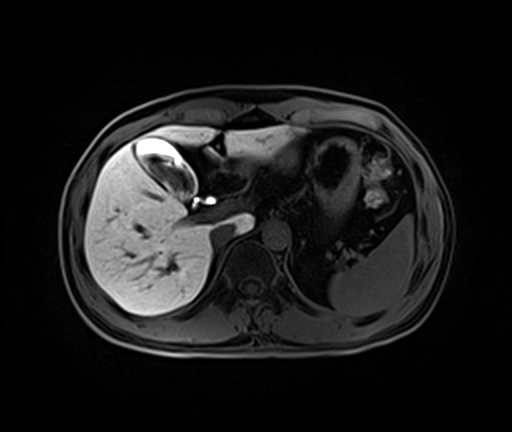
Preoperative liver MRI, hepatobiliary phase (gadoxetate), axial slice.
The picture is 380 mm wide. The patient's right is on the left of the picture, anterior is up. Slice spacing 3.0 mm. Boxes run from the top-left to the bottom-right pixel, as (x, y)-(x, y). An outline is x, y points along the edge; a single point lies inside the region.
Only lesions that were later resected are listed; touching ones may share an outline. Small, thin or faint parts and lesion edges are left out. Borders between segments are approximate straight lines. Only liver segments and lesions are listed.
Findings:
- Segment 1: outline (244, 212) (255, 216) (255, 225) (250, 227) (245, 233) (236, 235) (236, 232) (234, 231) (234, 228) (236, 227) (235, 223) (230, 223) (229, 225) (220, 223) (232, 214) (243, 214)
- Segment 3: outline (284, 124) (303, 126) (309, 130) (309, 133) (284, 143) (273, 152) (271, 159) (265, 163) (262, 163) (255, 155) (232, 155) (231, 157) (228, 155) (224, 136) (222, 135) (224, 130) (259, 130) (268, 126) (283, 126) and outline (288, 146) (293, 146) (297, 152) (297, 165) (291, 171) (282, 171) (276, 163) (276, 156)
- Segment 4: outline (160, 126) (211, 126) (217, 129) (213, 139) (207, 143) (178, 143) (175, 139) (166, 139) (159, 135) (142, 137) (134, 143) (134, 140) (155, 132)
- Segment 7: outline (86, 232) (209, 238) (211, 257) (205, 268) (203, 283) (189, 301) (176, 305) (173, 309) (161, 313) (130, 311) (120, 305) (96, 279) (88, 263)
- Segment 8: outline (130, 142) (135, 144) (133, 155) (137, 165) (187, 210) (186, 224) (219, 222) (219, 227) (216, 227) (209, 237) (86, 231) (100, 168) (112, 154)
- Hepatic lesion: outline (288, 146) (293, 146) (297, 152) (297, 165) (291, 171) (282, 171) (276, 163) (276, 156); in segment 3; longest diameter 20 mm here; darker than the surrounding parenchyma